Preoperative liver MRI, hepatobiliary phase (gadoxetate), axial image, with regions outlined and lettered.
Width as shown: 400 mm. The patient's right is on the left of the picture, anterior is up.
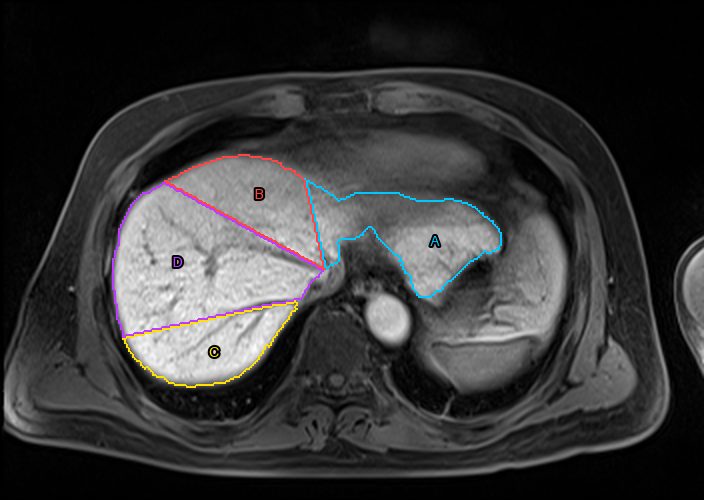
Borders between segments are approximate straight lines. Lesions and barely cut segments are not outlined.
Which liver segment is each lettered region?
A: segment II
B: segment IV
C: segment VII
D: segment VIII